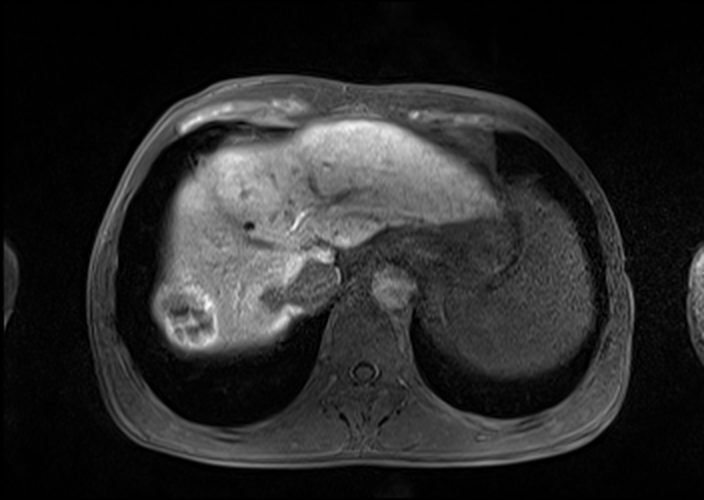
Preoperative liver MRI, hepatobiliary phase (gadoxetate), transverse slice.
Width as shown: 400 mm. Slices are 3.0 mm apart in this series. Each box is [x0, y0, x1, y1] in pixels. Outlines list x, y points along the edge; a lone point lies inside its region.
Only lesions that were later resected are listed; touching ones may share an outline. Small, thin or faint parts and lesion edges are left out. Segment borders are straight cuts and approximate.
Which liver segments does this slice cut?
Segments 1, 2, 4, 7 and 8.
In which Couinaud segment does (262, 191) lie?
Segment 4.
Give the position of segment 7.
Outline 274,296 286,306 299,306 303,313 294,317 279,337 249,351 186,351 166,335 166,328 170,326.
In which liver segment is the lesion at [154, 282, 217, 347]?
Segment 8 with extension into segment 7.
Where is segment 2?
[310, 120, 493, 245].